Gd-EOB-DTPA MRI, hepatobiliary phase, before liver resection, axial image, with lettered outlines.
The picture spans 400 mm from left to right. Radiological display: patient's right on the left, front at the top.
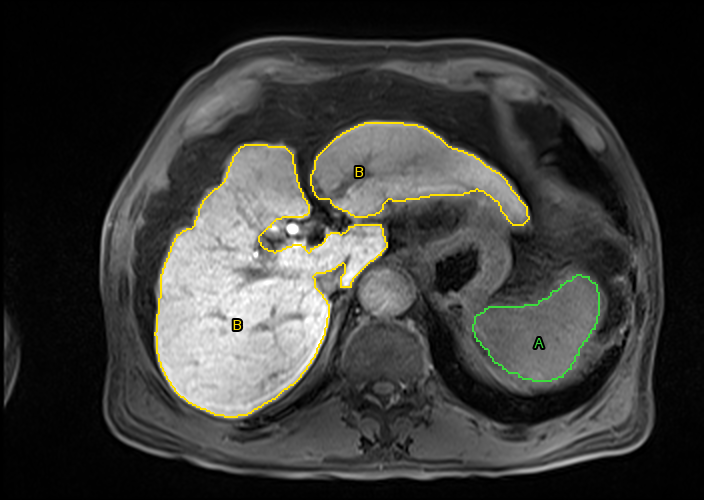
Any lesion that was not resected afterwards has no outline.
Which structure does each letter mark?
A: spleen
B: liver